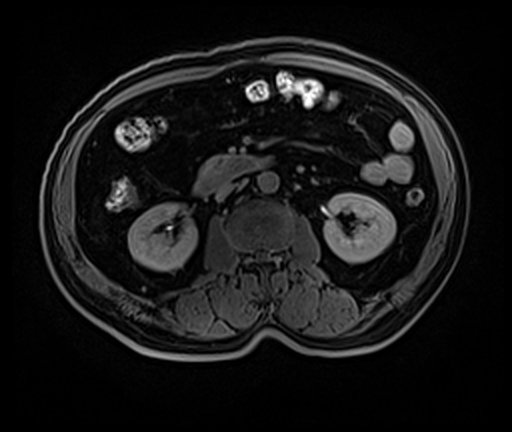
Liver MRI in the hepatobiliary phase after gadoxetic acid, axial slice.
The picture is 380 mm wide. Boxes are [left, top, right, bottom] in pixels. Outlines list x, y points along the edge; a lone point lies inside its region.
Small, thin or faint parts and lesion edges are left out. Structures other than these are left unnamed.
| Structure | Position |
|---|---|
| paraspinal muscle group (erector spinae) | [176, 292, 235, 337] and [210, 274, 261, 329] and [270, 272, 357, 335] |